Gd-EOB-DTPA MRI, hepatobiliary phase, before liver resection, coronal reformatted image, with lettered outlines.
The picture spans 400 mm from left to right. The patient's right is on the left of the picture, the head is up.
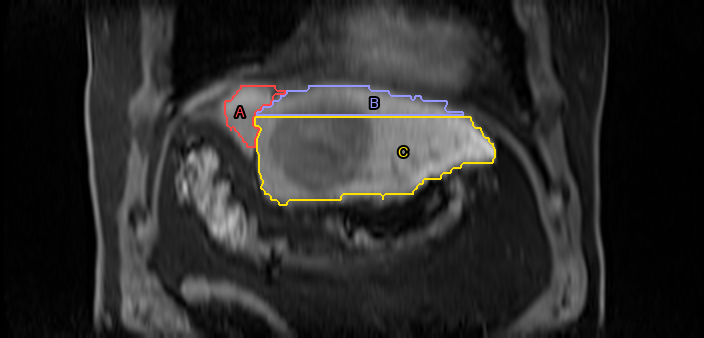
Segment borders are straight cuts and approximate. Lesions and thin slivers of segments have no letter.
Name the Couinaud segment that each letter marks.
A: segment IV (left medial section)
B: segment II (left lateral section, superior)
C: segment III (left lateral section, inferior)